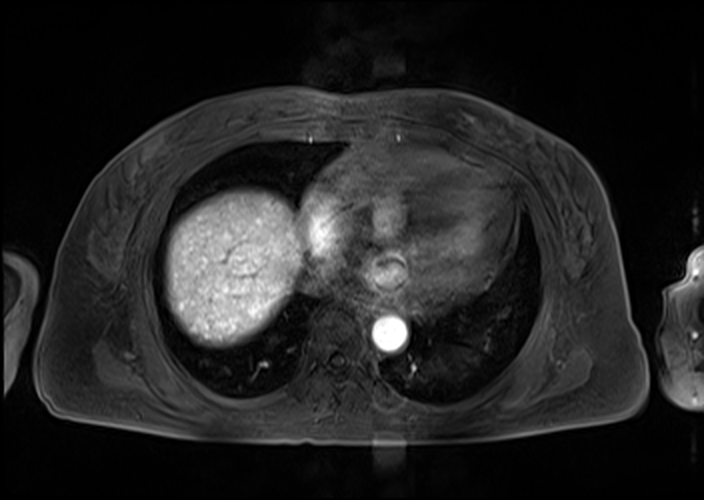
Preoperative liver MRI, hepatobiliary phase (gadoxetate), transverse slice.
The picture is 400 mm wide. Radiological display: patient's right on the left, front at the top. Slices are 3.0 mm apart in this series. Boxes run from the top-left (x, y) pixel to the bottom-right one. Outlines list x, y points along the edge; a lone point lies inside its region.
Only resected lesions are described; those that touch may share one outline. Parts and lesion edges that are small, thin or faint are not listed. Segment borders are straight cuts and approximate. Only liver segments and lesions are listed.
S4: outline 232,188 267,188 277,192 291,206 305,240 303,273 299,281 180,219 204,198. S7: outline 282,288 297,289 287,305 255,337 231,347 200,345 182,331 170,311 172,306. S8 is seen at outline 178,220 297,280 297,287 168,307 168,236.
No resected lesion lies on this slice.